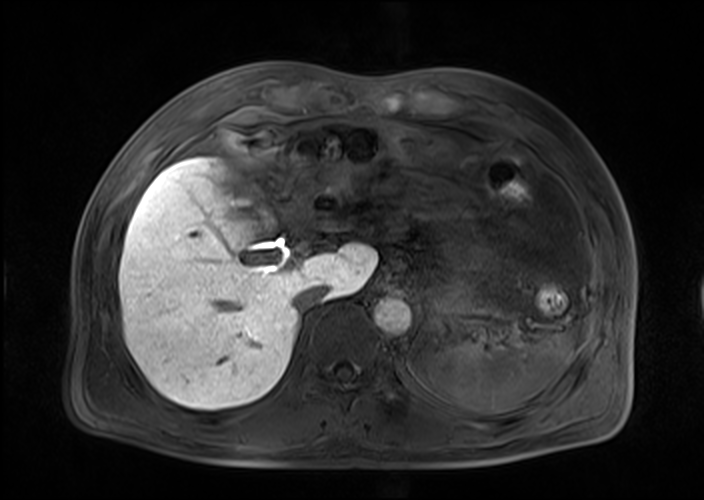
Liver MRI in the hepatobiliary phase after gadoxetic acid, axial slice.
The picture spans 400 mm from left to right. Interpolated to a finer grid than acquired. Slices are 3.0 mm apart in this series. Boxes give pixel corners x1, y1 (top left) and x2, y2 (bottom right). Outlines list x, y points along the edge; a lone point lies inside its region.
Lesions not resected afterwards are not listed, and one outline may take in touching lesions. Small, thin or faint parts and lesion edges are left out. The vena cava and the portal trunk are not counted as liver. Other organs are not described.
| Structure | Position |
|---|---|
| liver | outline 194,158 217,160 227,170 227,215 249,232 237,252 242,266 258,274 295,274 308,258 346,244 365,244 377,254 371,275 357,291 324,301 328,288 316,285 289,300 297,319 283,373 263,395 225,407 184,405 148,379 128,347 120,295 126,236 144,194 160,174 |
| spleen | x1=438 y1=340 x2=569 y2=409 |